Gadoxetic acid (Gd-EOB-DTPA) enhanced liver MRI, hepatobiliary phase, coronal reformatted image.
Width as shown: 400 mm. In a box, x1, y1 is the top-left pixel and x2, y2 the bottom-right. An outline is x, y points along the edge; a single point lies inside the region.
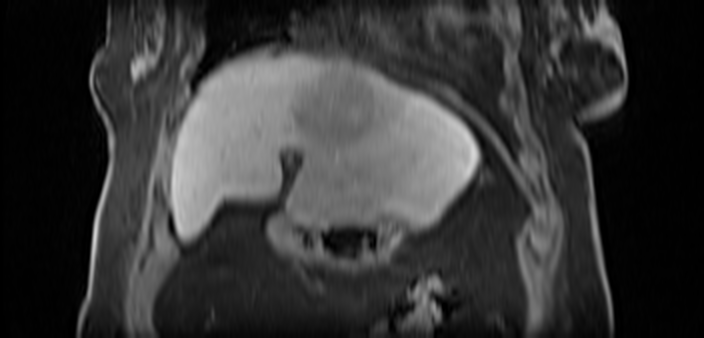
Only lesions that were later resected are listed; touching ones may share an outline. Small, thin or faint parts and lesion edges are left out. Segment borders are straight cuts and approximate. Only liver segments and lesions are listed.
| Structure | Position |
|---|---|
| segment 2 | (368, 114) |
| segment 3 | (414, 188) |
| segment 4 | (250, 110) |
| segment 5 | (193, 197) |
| segment 8 | (189, 138) |
| lesion | x1=292 y1=63 x2=383 y2=147; in segment 2, extending into segment 4; longest diameter 56 mm here |